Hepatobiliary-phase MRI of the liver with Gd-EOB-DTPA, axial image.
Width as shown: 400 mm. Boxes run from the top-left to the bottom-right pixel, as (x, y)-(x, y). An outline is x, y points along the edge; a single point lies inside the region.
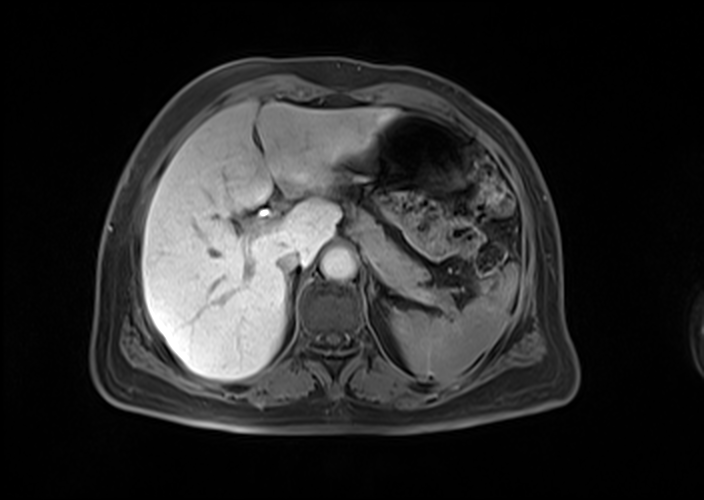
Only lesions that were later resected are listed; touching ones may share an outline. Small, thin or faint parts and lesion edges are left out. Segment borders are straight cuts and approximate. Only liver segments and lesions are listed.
Segment I is seen at outline (310, 198) (325, 198) (330, 204) (337, 204) (341, 219) (335, 224) (335, 235) (317, 250) (309, 267) (302, 267) (295, 251) (280, 251) (272, 228) (298, 202). Segment III is seen at outline (270, 102) (308, 110) (383, 106) (395, 108) (399, 113) (383, 126) (367, 151) (342, 157) (333, 166) (333, 177) (327, 187) (310, 189) (292, 199) (272, 181) (256, 129) (258, 108). Segment IV occupies outline (242, 100) (251, 100) (257, 108) (251, 141) (263, 156) (271, 176) (271, 195) (263, 203) (251, 207) (242, 207) (178, 153) (184, 140) (200, 124). Segment V: outline (176, 154) (181, 154) (241, 206) (241, 209) (229, 212) (231, 227) (238, 236) (260, 228) (271, 230) (281, 253) (277, 257) (142, 259) (150, 200) (158, 178). Segment VI occupies outline (150, 258) (275, 258) (275, 265) (285, 278) (285, 331) (275, 355) (253, 375) (235, 381) (194, 375) (168, 349) (164, 336) (148, 315) (142, 287) (142, 260).
No lesion that was later resected is cut by this slice.